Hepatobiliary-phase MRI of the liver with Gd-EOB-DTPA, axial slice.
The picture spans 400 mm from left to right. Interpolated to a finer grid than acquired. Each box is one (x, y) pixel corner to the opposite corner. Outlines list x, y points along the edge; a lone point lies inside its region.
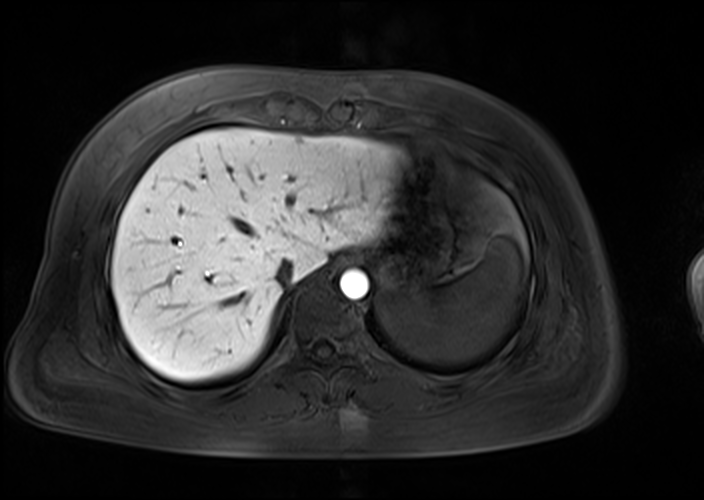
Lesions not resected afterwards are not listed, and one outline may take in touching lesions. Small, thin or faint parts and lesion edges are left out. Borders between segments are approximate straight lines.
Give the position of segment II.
(282, 136) to (401, 253).
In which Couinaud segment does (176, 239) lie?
Segment VIII.
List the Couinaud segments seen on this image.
Segments I, II, IV, VII and VIII.